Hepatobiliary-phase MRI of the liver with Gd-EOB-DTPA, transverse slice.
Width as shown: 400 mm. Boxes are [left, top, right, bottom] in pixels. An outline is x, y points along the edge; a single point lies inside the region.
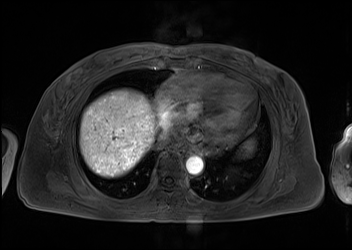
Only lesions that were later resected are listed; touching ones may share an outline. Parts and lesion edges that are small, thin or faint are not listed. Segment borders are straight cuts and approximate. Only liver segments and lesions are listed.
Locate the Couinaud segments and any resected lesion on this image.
S4 is seen at outline 120,87 137,89 141,91 149,101 157,120 154,140 84,111 94,99 109,90. S7: outline 148,146 151,146 141,159 131,169 115,178 104,178 97,175 88,167 83,158 115,154. S8 lies at outline 83,112 153,140 153,142 151,145 132,148 125,151 83,157 80,154 79,145 79,125.
This slice passes through no resected lesion.